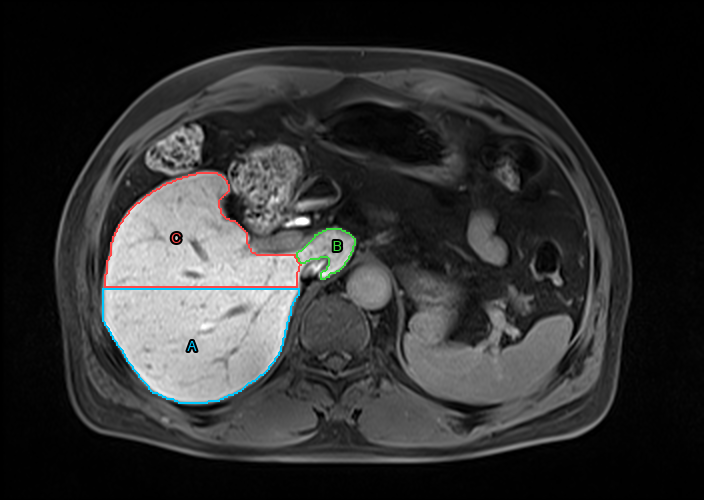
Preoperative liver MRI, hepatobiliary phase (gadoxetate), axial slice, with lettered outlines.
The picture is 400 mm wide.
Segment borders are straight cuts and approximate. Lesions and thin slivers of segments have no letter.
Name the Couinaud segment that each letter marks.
A: segment 6
B: segment 1
C: segment 5